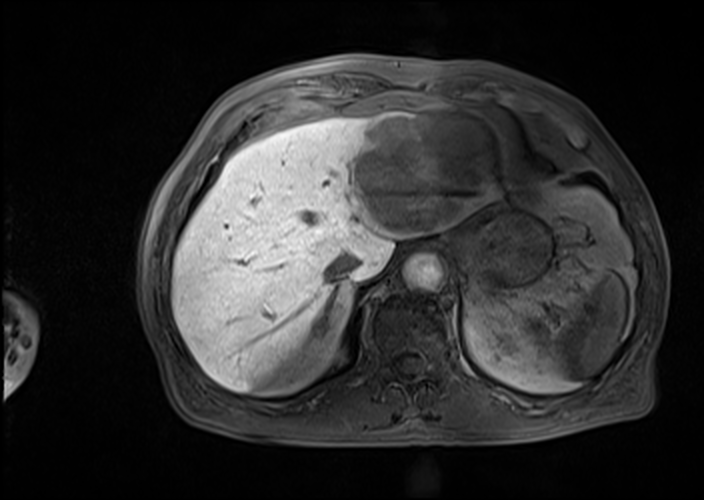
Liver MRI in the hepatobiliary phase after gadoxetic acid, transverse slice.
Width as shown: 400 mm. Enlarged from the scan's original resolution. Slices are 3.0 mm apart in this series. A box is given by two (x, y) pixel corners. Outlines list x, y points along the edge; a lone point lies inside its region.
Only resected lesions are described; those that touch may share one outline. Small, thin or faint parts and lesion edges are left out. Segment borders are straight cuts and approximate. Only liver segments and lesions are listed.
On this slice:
- Segment I: (346, 230)-(393, 281)
- Segment II: (336, 112)-(505, 239)
- Segment IV: outline (332, 118) (337, 122) (353, 211) (361, 230) (345, 245) (232, 163) (232, 158) (244, 148) (266, 136)
- Segment VII: (170, 258)-(335, 391)
- Segment VIII: outline (228, 164) (233, 164) (339, 240) (347, 251) (329, 259) (172, 267) (180, 236) (196, 211) (194, 208) (216, 185)
- Lesion: (352, 116)-(487, 235); in segment II; measuring 81 mm on this slice; hypointense relative to the liver